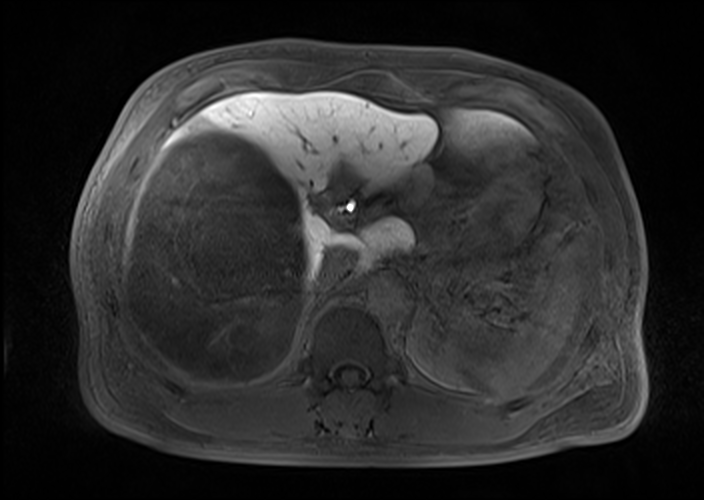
Gd-EOB-DTPA MRI, hepatobiliary phase, before liver resection, transverse slice.
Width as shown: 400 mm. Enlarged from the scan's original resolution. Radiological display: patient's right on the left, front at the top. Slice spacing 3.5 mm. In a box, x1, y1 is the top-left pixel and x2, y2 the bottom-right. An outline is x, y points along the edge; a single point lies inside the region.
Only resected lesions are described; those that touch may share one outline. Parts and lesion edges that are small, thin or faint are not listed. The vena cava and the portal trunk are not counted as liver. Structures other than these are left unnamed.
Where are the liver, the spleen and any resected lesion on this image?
The liver lies at x1=120 y1=90 x2=437 y2=391 and x1=442 y1=110 x2=535 y2=149. Spleen: outline 562,276 577,278 579,293 551,361 521,385 490,387 474,369 474,362 495,354 496,348 522,326 535,324 540,306. The hepatic lesion is seen at x1=120 y1=128 x2=313 y2=387, longest diameter 149 mm here, hypointense relative to the liver.